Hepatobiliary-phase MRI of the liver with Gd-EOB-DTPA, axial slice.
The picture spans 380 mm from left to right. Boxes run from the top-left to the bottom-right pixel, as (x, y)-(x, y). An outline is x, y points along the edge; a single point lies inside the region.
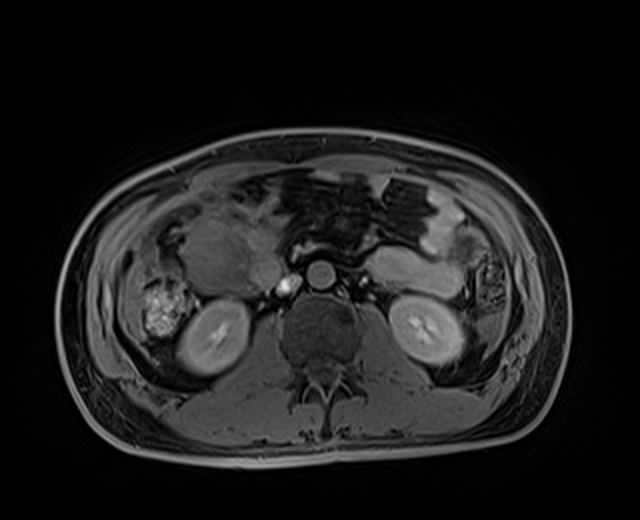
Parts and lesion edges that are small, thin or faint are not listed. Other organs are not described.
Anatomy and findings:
- Right paraspinal muscle group (erector spinae): (174, 392)-(319, 445)
- Left paraspinal muscle group (erector spinae): (334, 386)-(491, 437)